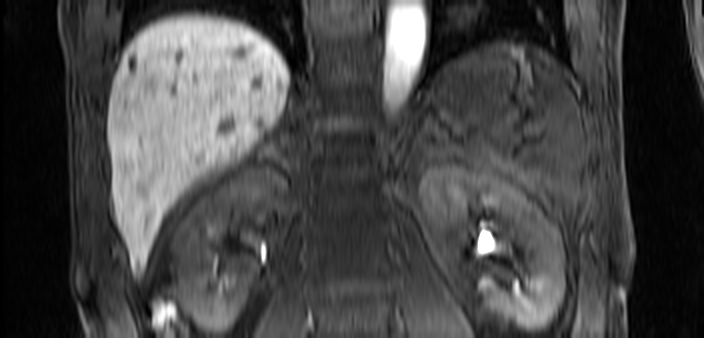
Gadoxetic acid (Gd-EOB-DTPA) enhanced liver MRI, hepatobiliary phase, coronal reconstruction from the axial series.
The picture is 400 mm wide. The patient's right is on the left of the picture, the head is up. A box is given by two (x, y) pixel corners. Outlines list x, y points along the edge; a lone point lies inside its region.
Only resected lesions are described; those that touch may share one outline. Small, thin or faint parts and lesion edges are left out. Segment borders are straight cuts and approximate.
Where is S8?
Outline (180, 11) (203, 11) (195, 19) (197, 40) (205, 59) (209, 104) (199, 112) (199, 120) (108, 120) (112, 85) (130, 43) (153, 21) (178, 16).
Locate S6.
Outline (200, 121) (270, 121) (271, 125) (241, 157) (231, 157) (222, 168) (192, 179) (175, 196) (163, 212) (137, 274) (118, 222) (142, 217) (162, 199) (164, 180) (188, 162).
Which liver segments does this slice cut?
S5, S6, S7 and S8.
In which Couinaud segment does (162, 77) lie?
S8.